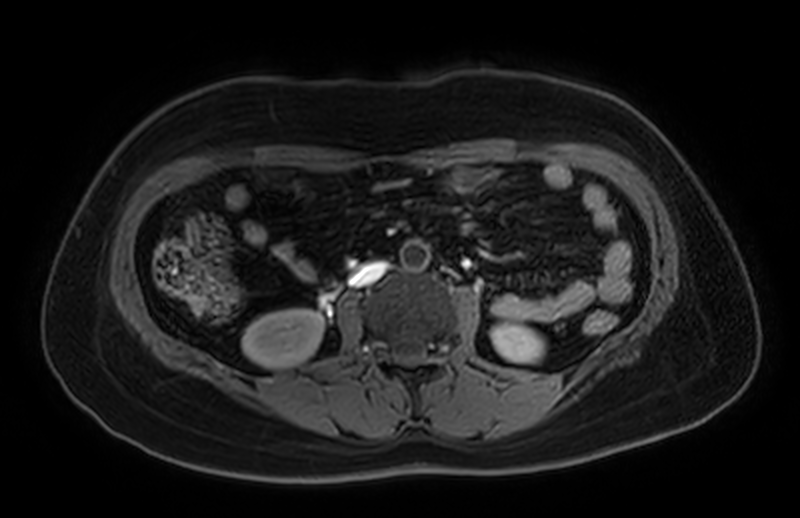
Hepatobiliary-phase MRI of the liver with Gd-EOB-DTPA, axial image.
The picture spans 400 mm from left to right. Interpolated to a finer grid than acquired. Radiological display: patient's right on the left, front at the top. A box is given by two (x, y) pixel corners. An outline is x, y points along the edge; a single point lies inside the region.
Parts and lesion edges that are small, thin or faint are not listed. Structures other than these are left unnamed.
Right paraspinal muscle group: (258, 368)-(401, 437). The left paraspinal muscle group lies at (420, 374)-(559, 437).